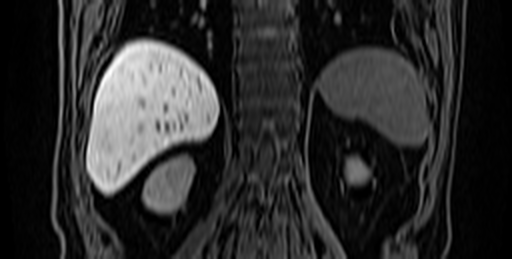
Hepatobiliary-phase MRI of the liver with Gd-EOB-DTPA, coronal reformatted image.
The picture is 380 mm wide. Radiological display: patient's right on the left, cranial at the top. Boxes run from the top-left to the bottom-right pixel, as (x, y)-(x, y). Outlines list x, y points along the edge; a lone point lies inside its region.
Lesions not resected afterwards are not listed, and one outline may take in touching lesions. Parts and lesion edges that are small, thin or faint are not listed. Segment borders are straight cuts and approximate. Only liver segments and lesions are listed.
Segment VI (right posterior section, inferior): outline (94, 113) (217, 113) (217, 120) (202, 141) (174, 141) (172, 145) (164, 145) (160, 153) (153, 154) (152, 161) (143, 163) (128, 185) (108, 197) (96, 189) (86, 164) (88, 159) (84, 156) (88, 152) (86, 142) (90, 140). Segment VII (right posterior section, superior) occupies outline (131, 40) (162, 40) (165, 45) (171, 45) (179, 53) (193, 57) (207, 74) (209, 83) (219, 98) (217, 112) (94, 112) (94, 98) (98, 86) (114, 59) (114, 53) (118, 53) (122, 45) (128, 45).
No resected lesion lies on this slice.